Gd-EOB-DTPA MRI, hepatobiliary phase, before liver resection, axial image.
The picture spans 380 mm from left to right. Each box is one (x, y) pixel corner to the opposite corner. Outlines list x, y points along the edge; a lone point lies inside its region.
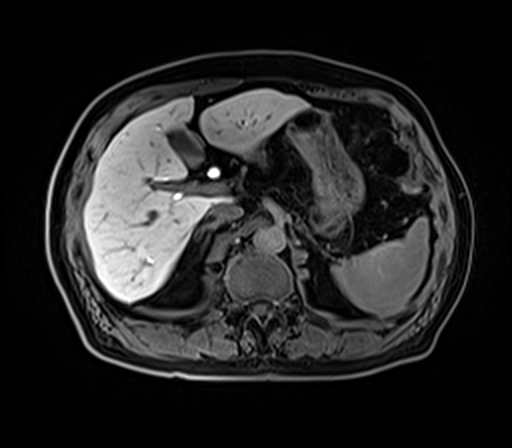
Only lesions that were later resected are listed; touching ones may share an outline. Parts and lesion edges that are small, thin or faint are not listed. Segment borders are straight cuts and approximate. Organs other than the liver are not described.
S3 occupies outline 262,88 297,96 307,107 300,109 277,129 268,133 249,155 210,143 200,125 204,110 242,92. S4 lies at outline 178,98 193,98 193,113 181,129 168,129 165,132 165,139 185,166 185,173 178,169 145,135 142,135 130,123 132,120. S5 is seen at outline 128,124 145,136 185,174 181,179 166,179 157,185 176,198 209,198 211,203 205,211 84,211 92,193 94,174 100,158 110,142. S6 occupies outline 94,210 124,214 203,212 203,215 193,224 183,249 175,258 161,285 139,299 124,301 116,297 96,273 94,256 84,225 84,212.